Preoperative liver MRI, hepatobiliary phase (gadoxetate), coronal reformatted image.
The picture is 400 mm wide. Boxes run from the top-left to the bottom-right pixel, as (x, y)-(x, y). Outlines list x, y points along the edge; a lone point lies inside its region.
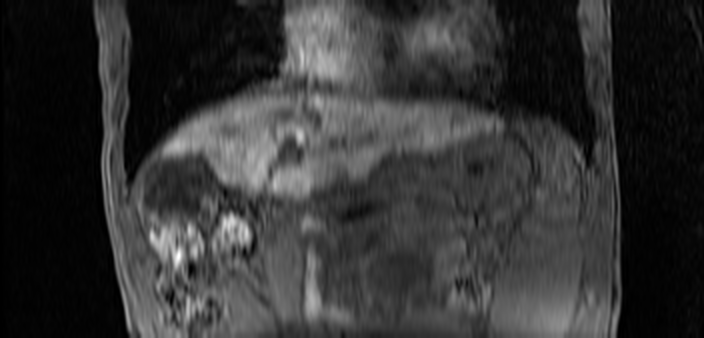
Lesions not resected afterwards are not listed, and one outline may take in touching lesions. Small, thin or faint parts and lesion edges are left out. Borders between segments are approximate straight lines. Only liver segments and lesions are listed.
Segment II lies at outline (313, 100) (470, 106) (473, 111) (498, 116) (501, 125) (478, 136) (457, 136) (444, 147) (399, 147) (388, 153) (312, 152) (312, 128) (316, 125). Segment III is seen at outline (311, 153) (386, 153) (387, 157) (381, 157) (362, 179) (336, 179) (328, 189) (313, 189) (310, 200) (283, 200) (280, 194) (270, 194) (270, 175) (294, 174). Segment IV occupies outline (247, 100) (310, 100) (315, 117) (309, 157) (294, 173) (271, 173) (261, 194) (246, 194) (244, 189) (223, 184) (218, 170) (207, 168) (202, 157) (180, 157) (176, 151) (182, 146) (181, 132) (238, 127) (236, 117) (248, 109). Segment VIII lies at outline (239, 100) (245, 101) (247, 109) (235, 117) (238, 126) (181, 131) (181, 146) (175, 149) (179, 157) (148, 162) (158, 157) (164, 138) (179, 121) (213, 106) (236, 106).